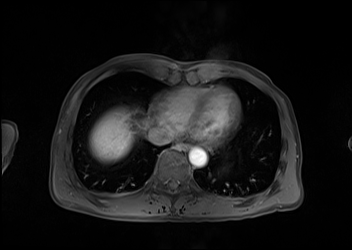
Gadoxetic acid (Gd-EOB-DTPA) enhanced liver MRI, hepatobiliary phase: 9 axial slices through the liver, ordered from head to feet.
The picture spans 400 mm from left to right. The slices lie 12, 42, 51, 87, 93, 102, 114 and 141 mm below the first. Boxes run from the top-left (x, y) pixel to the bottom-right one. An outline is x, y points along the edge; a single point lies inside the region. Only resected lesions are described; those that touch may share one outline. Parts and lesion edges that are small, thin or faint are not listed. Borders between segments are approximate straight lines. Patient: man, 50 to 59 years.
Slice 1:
Shows segments IV, VII and VIII.
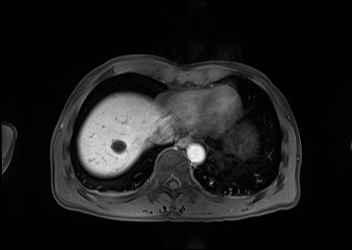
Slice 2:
Shows segments IV, VII and VIII.
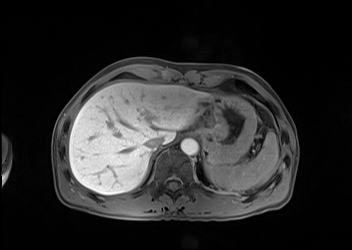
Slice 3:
Shows segments I, II, IV, VII and VIII.
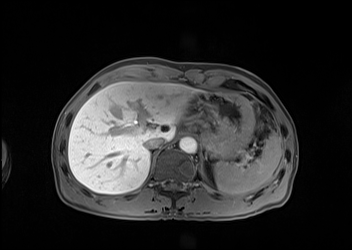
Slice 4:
Shows segments I, III, IV, V and VI.
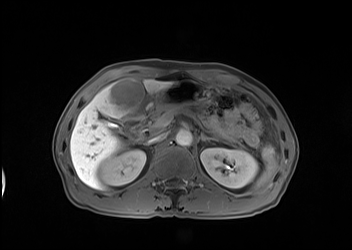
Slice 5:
Shows segments III, IV, V and VI. Liver lesion at (108, 78) to (145, 112), located in segment IV, measuring 44 mm on this slice, darker than the surrounding parenchyma.
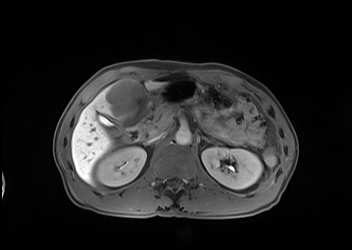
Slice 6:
Shows segments III, IV, V and VI. Liver lesion at (105, 78) to (145, 118), in segment IV, longest diameter 49 mm here, hypointense to the surrounding liver.
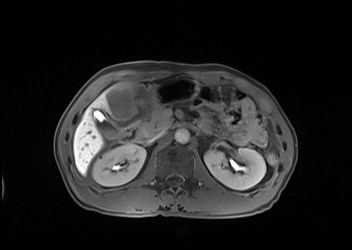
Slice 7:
Shows segments IV, V and VI. Liver lesion at (105, 88) to (137, 119), located in segment IV, longest diameter 42 mm here, hypointense relative to the liver.
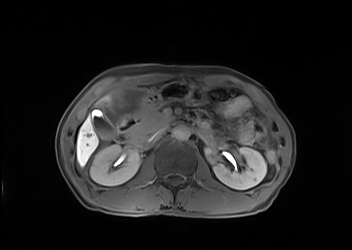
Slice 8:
Shows the liver.
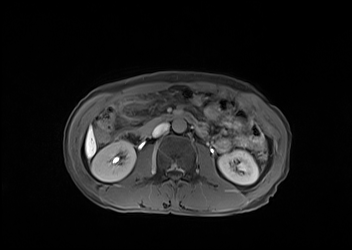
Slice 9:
Shows segment VI.
Overall: liver lesion in segment IV, up to 49 mm across; later resected. Pathology after resection: hepatocellular carcinoma.